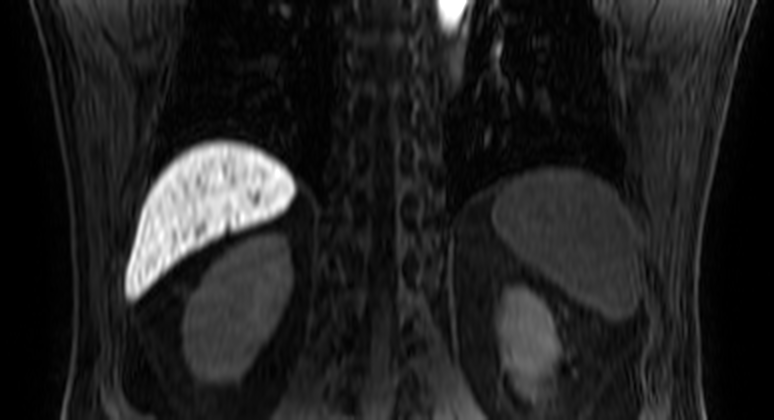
Liver MRI in the hepatobiliary phase after gadoxetic acid, coronal reconstruction from the axial series.
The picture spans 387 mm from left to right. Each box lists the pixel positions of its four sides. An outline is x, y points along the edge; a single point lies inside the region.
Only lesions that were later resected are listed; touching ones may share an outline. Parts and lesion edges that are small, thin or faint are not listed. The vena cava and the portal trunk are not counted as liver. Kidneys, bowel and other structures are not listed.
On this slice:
- Liver: outline (203, 144) (244, 144) (272, 156) (293, 177) (287, 202) (254, 223) (215, 235) (183, 255) (168, 271) (159, 271) (142, 291) (125, 295) (124, 273) (142, 201) (163, 172)
- Spleen: outline (535, 172) (580, 172) (589, 180) (598, 180) (611, 193) (617, 214) (629, 233) (635, 270) (639, 273) (635, 281) (637, 310) (630, 319) (611, 323) (594, 307) (571, 299) (546, 275) (523, 263) (496, 234) (496, 197) (507, 184)
No resected lesion lies on this slice.